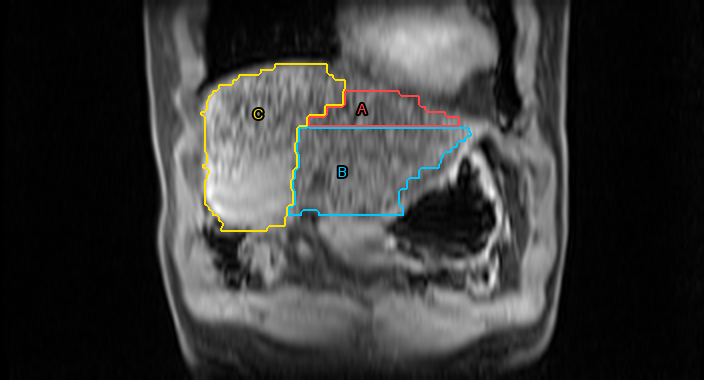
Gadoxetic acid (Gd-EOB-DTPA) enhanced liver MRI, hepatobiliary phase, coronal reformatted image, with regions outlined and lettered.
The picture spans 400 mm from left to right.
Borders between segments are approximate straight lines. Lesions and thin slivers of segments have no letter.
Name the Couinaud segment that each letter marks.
A: segment 2
B: segment 3
C: segment 4